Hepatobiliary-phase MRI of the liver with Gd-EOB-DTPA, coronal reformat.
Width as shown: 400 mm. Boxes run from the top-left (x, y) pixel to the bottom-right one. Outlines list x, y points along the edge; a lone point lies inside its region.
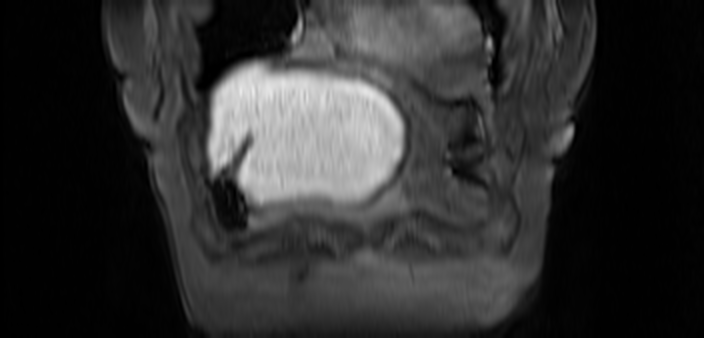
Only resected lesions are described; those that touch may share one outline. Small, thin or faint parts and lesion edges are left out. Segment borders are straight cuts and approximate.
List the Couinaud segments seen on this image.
Segments II, III and IV.
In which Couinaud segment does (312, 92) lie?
Segment II (left lateral section, superior).
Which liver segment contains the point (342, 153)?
Segment III (left lateral section, inferior).
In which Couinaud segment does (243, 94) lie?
Segment IV (left medial section).
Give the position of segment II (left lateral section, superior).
Outline 300,74 332,74 335,79 360,79 363,85 371,85 373,90 384,95 391,110 266,110 273,100 296,83.